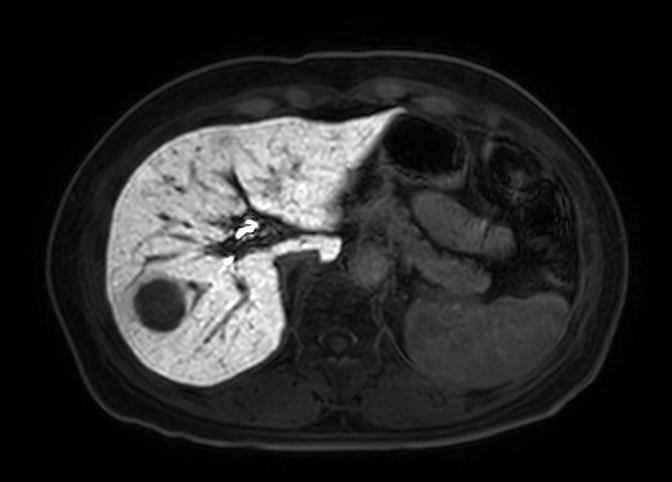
Hepatobiliary-phase MRI of the liver with Gd-EOB-DTPA, axial image.
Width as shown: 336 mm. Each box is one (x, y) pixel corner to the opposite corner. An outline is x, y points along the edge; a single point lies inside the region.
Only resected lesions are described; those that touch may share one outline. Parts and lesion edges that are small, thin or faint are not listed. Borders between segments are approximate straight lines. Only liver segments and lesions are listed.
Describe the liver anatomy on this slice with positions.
Segment I (caudate lobe) occupies outline 308,232 325,232 337,236 341,242 339,253 329,261 324,261 315,251 309,249 288,251 275,257 270,255 272,253 270,248 278,242 285,242. Segment III (left lateral section, inferior) lies at outline 388,108 405,111 394,115 381,128 373,147 347,170 337,192 339,219 331,229 304,229 256,209 246,199 238,179 232,126 274,118 341,124 381,114. Segment IV (left medial section) occupies outline 212,126 231,126 237,175 232,171 227,181 247,202 241,215 222,217 132,181 136,170 164,144. Segment V (right anterior section, inferior) is seen at outline 130,180 216,216 227,216 233,231 225,239 212,241 209,251 216,258 231,254 236,262 256,252 271,252 271,269 110,305 106,291 110,226 116,202. Segment VI (right posterior section, inferior) is seen at outline 272,268 283,314 277,345 261,361 215,383 186,383 148,367 136,355 112,315 110,306 116,304. Focal liver lesion: outline 152,278 173,280 185,296 185,317 173,333 158,333 153,329 148,329 136,317 134,307 136,292 142,284, in segment VI with extension into segment V, longest diameter 30 mm here, hypointense relative to the liver.